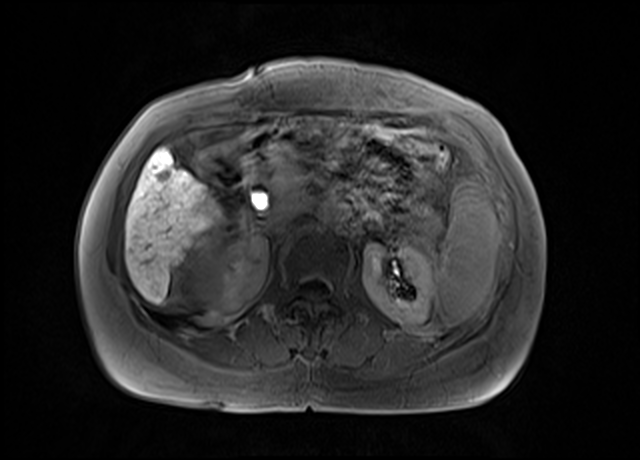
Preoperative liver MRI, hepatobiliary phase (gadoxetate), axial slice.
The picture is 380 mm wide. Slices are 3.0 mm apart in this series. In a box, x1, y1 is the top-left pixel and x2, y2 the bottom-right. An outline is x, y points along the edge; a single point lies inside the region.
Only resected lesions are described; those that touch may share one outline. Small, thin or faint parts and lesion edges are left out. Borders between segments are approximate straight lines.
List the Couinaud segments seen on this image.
Segments V and VI.
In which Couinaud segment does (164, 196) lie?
Segment V.
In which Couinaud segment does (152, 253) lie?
Segment VI.